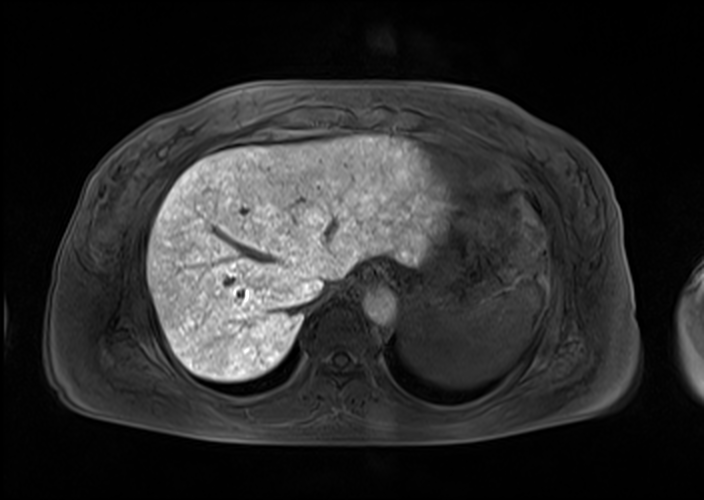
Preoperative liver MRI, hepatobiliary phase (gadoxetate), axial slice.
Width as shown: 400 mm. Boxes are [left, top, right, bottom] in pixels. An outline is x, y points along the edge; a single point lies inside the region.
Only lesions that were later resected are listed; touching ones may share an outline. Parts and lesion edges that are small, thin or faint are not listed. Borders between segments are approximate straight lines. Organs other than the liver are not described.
S1 lies at outline 336,264 347,264 348,266 351,266 351,269 337,281 326,281 324,279 324,272. S2 lies at outline 336,136 405,138 421,144 441,166 449,186 449,215 435,238 437,241 431,253 419,267 408,267 389,253 370,257 353,269 347,263 328,267 324,138. S4 occupies outline 314,140 323,140 323,219 327,240 327,269 323,277 316,277 160,207 178,176 214,150 221,152 242,144 279,146. S7 occupies outline 282,308 289,308 292,314 301,310 299,331 289,353 271,371 253,379 222,383 198,377 176,357 168,341 168,338. S8 lies at outline 158,208 321,278 321,295 315,301 297,307 282,307 166,337 158,325 146,281 146,246.
No resected lesion lies on this slice.